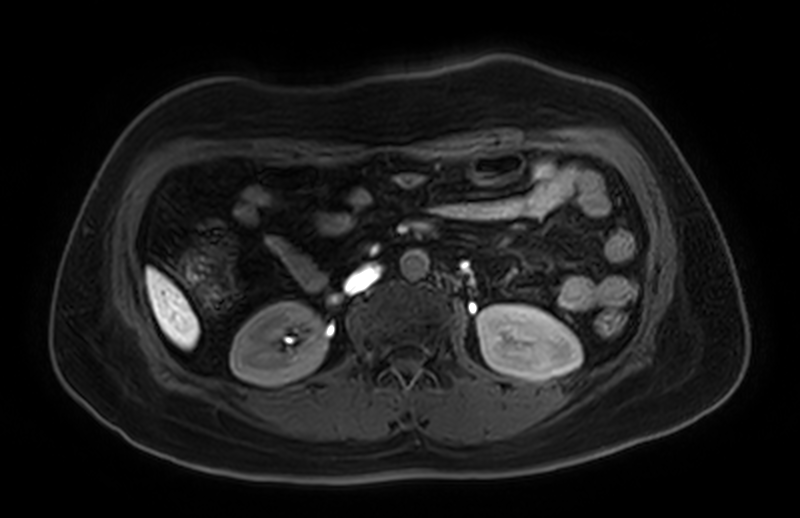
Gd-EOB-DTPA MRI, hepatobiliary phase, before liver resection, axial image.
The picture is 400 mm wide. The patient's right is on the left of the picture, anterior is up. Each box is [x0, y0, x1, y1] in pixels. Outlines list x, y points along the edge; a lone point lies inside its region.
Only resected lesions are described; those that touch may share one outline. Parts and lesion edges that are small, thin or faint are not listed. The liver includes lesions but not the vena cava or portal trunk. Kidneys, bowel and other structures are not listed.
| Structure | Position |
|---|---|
| liver | [148, 270, 197, 347] |
| right paraspinal muscle group | [246, 380, 399, 433] |
| left paraspinal muscle group | [410, 376, 561, 439] |